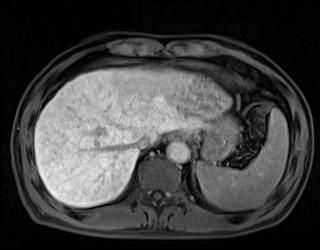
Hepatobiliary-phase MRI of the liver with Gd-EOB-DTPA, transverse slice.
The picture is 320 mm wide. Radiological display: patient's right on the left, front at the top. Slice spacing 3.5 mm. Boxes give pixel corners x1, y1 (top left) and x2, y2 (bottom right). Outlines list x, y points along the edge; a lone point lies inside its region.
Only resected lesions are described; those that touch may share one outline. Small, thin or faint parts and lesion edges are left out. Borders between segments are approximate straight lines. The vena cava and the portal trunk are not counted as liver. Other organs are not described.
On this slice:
- Liver: x1=34 y1=68 x2=231 y2=205
- Spleen: outline 274,109 278,110 286,126 287,143 284,165 273,188 264,200 255,206 226,209 213,204 200,186 197,164 201,162 211,168 225,168 237,172 250,168 268,142 269,121
- Lesion: x1=165 y1=76 x2=231 y2=123; in S2; longest diameter 67 mm here